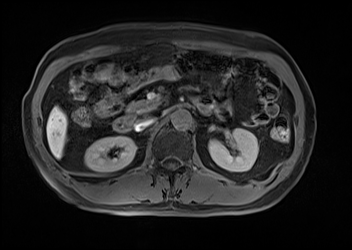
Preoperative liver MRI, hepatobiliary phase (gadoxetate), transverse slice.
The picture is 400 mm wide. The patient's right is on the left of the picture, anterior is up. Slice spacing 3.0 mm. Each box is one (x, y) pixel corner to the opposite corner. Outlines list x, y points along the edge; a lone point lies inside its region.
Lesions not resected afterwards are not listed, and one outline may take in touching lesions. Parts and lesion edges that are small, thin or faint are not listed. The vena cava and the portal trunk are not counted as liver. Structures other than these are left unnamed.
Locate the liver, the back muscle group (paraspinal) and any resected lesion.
The liver occupies (47, 105) to (67, 159). Right back muscle group (paraspinal): (84, 174) to (169, 203). Left back muscle group (paraspinal): (176, 174) to (258, 203).
No lesion that was later resected is cut by this slice.